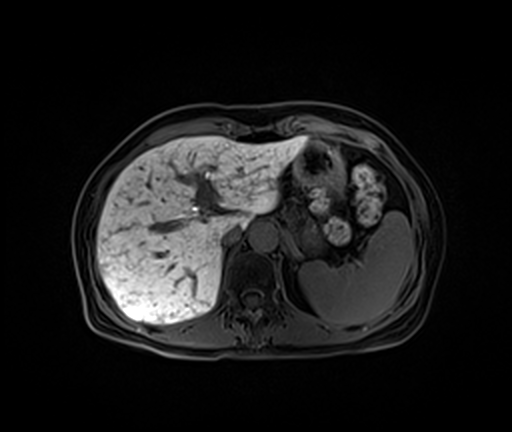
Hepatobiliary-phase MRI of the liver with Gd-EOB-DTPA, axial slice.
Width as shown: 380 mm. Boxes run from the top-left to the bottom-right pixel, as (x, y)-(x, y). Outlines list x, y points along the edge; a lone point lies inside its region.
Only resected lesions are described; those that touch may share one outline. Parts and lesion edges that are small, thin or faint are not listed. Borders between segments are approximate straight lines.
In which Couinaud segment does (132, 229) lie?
Segment VIII.
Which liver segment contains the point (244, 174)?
Segment III.
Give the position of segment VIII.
Outline (114, 182) (125, 184) (189, 212) (200, 222) (213, 222) (215, 229) (221, 234) (219, 243) (104, 269) (98, 259) (98, 226) (106, 198).
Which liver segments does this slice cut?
Segments I, III, IV, VII and VIII.
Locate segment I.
Outline (230, 212) (247, 212) (253, 217) (243, 229) (232, 227) (225, 233) (220, 233) (212, 220) (220, 214) (229, 214).
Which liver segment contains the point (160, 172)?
Segment IV.